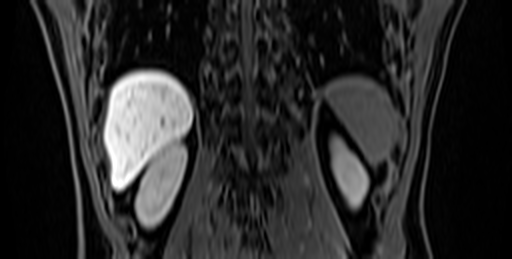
Gadoxetic acid (Gd-EOB-DTPA) enhanced liver MRI, hepatobiliary phase, coronal reformat.
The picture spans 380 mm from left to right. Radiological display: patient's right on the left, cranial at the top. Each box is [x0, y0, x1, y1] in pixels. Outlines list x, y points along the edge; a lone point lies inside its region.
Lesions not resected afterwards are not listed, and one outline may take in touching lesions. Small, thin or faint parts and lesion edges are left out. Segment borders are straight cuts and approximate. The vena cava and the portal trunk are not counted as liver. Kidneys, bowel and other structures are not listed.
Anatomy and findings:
- Liver: [104, 73, 191, 189]
- Spleen: [328, 85, 393, 161]
No resected lesion lies on this slice.